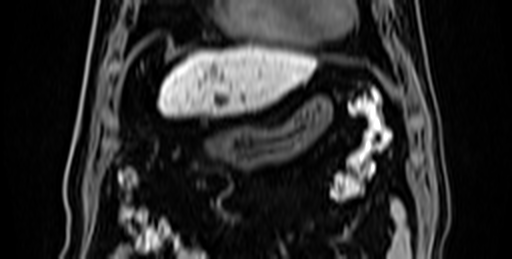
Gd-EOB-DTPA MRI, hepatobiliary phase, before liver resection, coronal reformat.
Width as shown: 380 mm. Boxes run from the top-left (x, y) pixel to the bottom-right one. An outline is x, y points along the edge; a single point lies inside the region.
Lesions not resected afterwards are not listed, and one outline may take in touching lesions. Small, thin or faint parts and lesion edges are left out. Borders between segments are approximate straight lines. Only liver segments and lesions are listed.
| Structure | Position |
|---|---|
| segment II | outline 234,45 289,45 291,49 303,49 305,53 313,53 317,57 317,63 309,79 303,80 300,84 194,84 200,49 217,49 220,53 222,49 232,49 |
| segment III | outline 193,85 293,85 293,87 284,96 279,96 273,104 263,104 257,112 237,112 235,116 180,116 181,113 188,112 188,98 |
| segment IV | outline 196,49 199,49 197,71 187,98 187,112 181,112 179,116 164,116 160,112 160,98 154,94 162,91 170,69 180,61 188,61 |